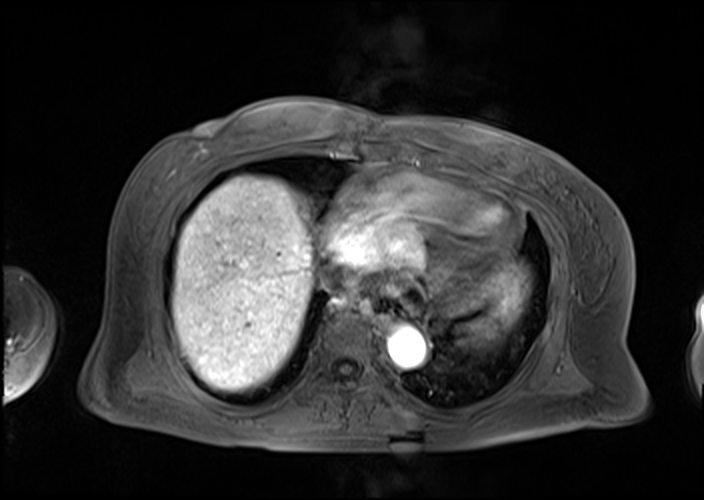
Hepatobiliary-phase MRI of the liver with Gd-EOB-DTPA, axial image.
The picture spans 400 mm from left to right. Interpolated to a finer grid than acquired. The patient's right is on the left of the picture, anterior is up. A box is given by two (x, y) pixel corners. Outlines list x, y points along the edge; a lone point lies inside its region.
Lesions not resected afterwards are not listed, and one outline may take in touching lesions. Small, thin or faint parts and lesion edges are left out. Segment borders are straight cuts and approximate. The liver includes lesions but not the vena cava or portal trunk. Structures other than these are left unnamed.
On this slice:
- Liver: box (174, 178)-(309, 387) and point (512, 279)